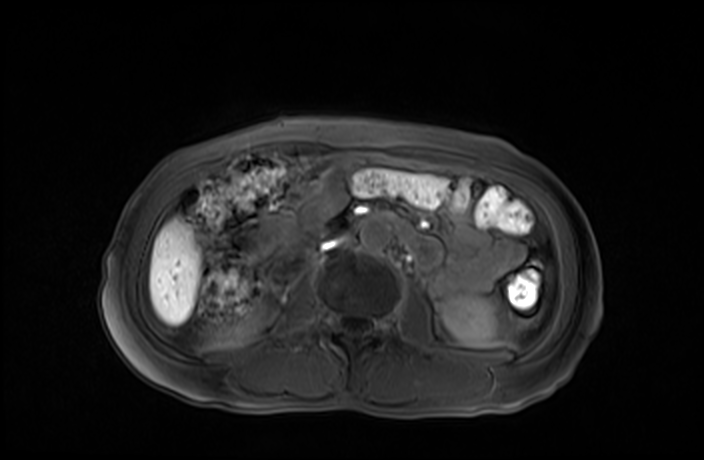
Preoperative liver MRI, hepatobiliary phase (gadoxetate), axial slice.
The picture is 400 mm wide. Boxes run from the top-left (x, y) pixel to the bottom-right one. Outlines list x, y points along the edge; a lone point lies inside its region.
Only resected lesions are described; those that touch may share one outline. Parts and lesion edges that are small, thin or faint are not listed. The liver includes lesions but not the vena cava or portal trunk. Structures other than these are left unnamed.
The liver lies at outline 172,218 179,218 189,228 199,256 191,315 177,325 158,317 150,295 152,246 160,228. The right back muscle group (paraspinal) lies at (289, 368). The left back muscle group (paraspinal) lies at outline 376,354 415,354 428,360 475,364 489,372 489,385 481,393 459,399 374,399 362,393 358,374 362,364.
This slice passes through no resected lesion.